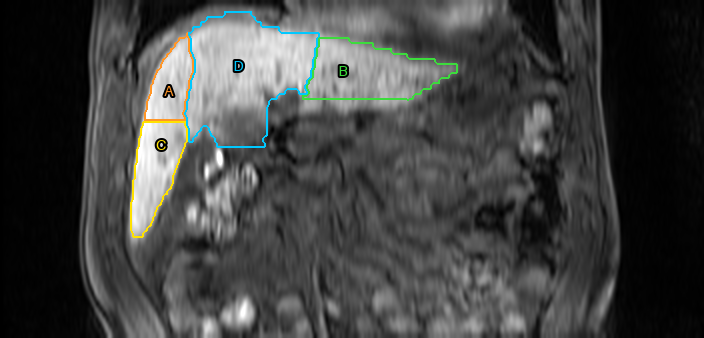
Gadoxetic acid (Gd-EOB-DTPA) enhanced liver MRI, hepatobiliary phase, coronal reformat, with regions outlined and lettered.
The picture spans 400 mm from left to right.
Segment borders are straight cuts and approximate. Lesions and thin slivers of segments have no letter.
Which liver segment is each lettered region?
A: segment VIII
B: segment II
C: segment V
D: segment IV